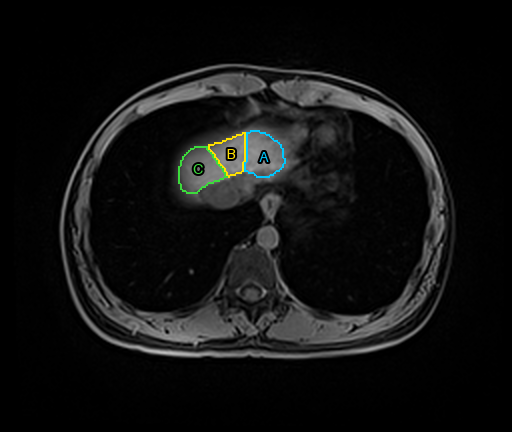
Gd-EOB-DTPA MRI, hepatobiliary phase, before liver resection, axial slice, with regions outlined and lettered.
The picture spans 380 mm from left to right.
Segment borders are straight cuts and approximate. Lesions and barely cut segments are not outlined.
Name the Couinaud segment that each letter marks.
A: segment II
B: segment IV
C: segment VIII